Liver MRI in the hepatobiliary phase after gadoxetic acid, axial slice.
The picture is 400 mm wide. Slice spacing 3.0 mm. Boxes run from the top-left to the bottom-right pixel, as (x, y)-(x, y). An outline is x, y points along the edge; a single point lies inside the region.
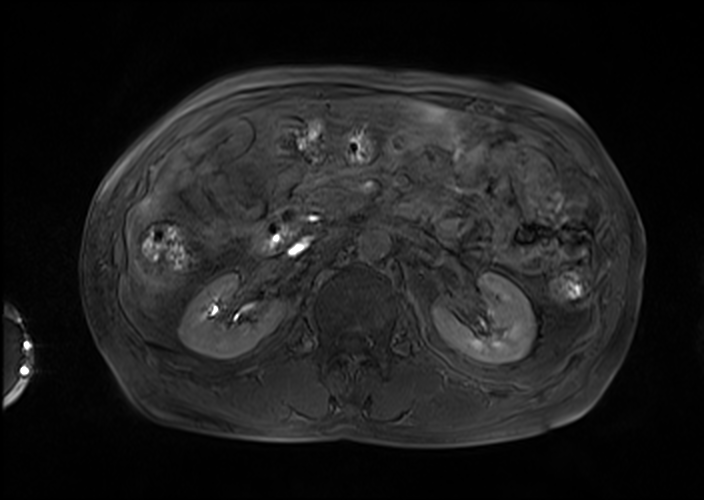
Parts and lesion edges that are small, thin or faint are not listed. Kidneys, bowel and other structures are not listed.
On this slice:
- Right back muscle group (paraspinal): (220, 358)-(343, 419)
- Left back muscle group (paraspinal): (433, 403)